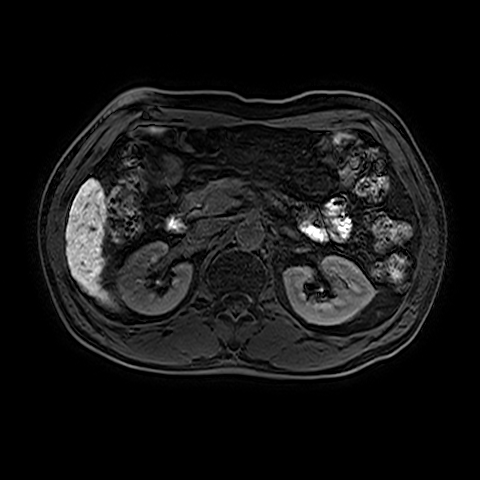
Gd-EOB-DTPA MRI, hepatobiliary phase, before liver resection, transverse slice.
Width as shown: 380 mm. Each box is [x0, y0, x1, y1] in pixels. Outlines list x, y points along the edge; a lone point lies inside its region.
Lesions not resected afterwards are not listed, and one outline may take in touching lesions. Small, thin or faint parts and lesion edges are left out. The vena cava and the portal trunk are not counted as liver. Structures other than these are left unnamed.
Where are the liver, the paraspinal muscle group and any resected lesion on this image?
Liver: [66, 179, 109, 303]. The right paraspinal muscle group lies at [126, 311, 231, 360]. The left paraspinal muscle group occupies [238, 317, 339, 367].